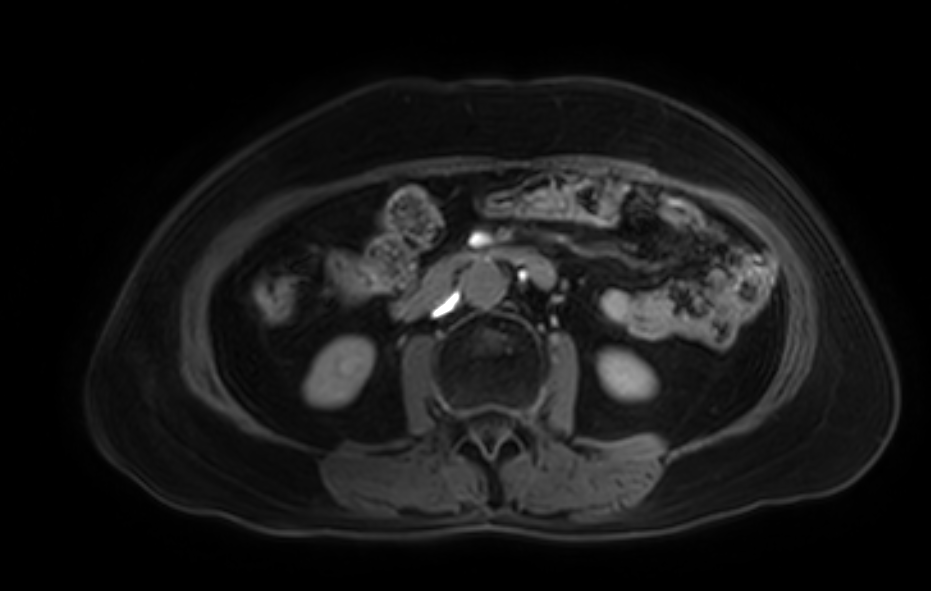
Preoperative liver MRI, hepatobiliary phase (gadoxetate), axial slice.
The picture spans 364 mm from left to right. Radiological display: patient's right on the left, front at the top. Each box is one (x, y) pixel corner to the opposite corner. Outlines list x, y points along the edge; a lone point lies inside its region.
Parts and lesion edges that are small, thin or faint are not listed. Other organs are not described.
On this slice:
- Right paraspinal muscle group: (320, 432) to (486, 516)
- Left paraspinal muscle group: (498, 438) to (660, 523)